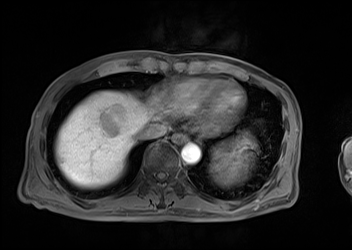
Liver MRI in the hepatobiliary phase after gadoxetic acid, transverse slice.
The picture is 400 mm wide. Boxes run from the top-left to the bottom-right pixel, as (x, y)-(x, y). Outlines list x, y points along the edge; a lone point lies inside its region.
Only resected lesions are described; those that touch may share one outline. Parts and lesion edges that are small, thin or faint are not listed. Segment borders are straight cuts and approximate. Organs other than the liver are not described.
Segment IV (left medial section): outline (98, 92) (111, 92) (128, 95) (143, 110) (143, 122) (138, 125) (81, 105) (83, 102) (85, 102). Segment VII (right posterior section, superior) is seen at outline (129, 140) (130, 145) (125, 152) (121, 166) (110, 178) (100, 183) (94, 185) (80, 185) (69, 176) (63, 166) (64, 164). Segment VIII (right anterior section, superior) is seen at outline (80, 106) (138, 126) (129, 135) (128, 140) (60, 164) (57, 159) (60, 132) (69, 116). The focal liver lesion occupies outline (112, 104) (120, 104) (127, 111) (127, 119) (123, 126) (119, 129) (120, 133) (116, 137) (111, 137) (106, 134) (100, 119) (101, 113), lying in segments IV and VIII, longest diameter 40 mm here.